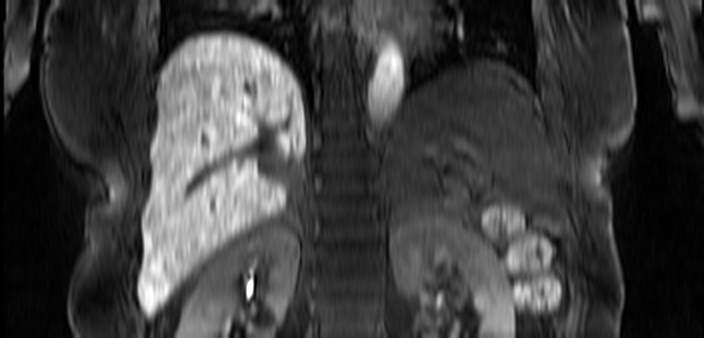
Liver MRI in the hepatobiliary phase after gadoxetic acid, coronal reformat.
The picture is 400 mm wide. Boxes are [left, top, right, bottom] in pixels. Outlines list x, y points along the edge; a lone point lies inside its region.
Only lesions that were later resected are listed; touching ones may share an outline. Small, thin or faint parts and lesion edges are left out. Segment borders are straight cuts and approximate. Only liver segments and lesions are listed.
{"Couinaud segment VI": "outline 229,163 297,164 291,178 285,180 285,209 280,216 253,221 217,252 209,252 171,291 157,315 145,316 138,289 144,262 140,217 146,209 154,169", "Couinaud segment VII": "outline 197,32 248,32 291,64 305,117 305,151 298,163 230,162 257,158 270,143 258,130 262,122 242,120 250,112 234,99 190,88 190,75 206,74 206,68 166,62 179,42", "Couinaud segment VIII": "outline 163,63 196,63 199,69 206,69 206,73 189,75 189,88 199,95 224,95 248,111 241,120 261,122 257,130 269,143 265,151 257,157 231,157 228,163 151,163 148,154"}